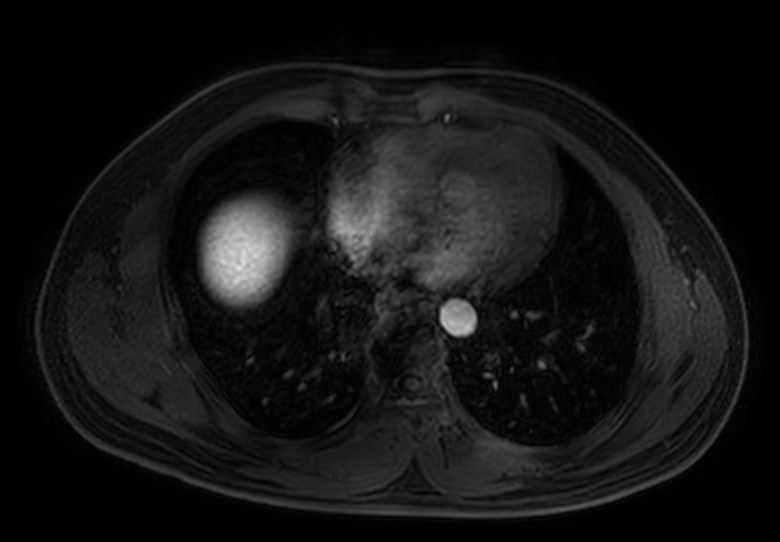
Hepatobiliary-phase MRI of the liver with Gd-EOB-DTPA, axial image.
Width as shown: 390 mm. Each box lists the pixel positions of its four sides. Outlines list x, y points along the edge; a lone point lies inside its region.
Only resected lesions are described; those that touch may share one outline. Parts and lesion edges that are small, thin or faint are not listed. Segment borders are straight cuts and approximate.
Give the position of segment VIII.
Outline (244, 198) (267, 198) (283, 210) (287, 222) (287, 263) (281, 269) (208, 281) (202, 255) (204, 224) (222, 206).
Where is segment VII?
Outline (282, 268) (285, 269) (281, 277) (277, 280) (277, 283) (265, 295) (253, 301) (228, 301) (227, 299) (222, 299) (208, 283) (217, 282) (218, 280) (227, 280) (228, 278) (249, 276) (250, 274) (259, 274) (260, 272) (281, 270).
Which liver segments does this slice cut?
Segments VII and VIII.
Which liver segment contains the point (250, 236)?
Segment VIII.